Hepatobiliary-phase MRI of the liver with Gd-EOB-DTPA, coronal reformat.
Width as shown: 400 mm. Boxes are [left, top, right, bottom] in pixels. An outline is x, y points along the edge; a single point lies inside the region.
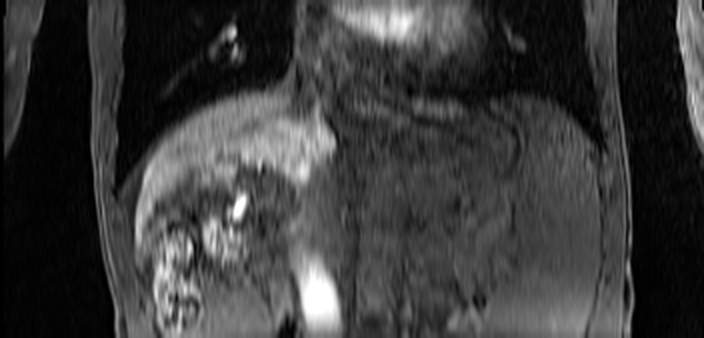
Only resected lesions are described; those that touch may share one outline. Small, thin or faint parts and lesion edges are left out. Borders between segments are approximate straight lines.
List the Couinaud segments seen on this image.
Couinaud segments I, II, V and VIII.
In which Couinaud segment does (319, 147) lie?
Couinaud segment I.
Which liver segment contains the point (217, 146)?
Couinaud segment VIII.